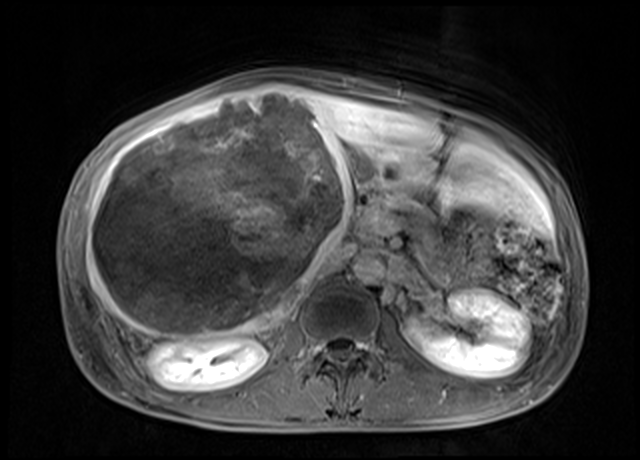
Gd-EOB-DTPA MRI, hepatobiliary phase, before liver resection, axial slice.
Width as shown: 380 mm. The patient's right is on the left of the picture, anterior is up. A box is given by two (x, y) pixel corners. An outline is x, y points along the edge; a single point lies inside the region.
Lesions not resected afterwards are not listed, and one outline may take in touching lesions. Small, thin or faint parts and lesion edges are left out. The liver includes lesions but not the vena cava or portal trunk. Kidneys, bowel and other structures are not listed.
{"liver": "box (86, 84)-(441, 343) and outline (464, 130) (475, 130) (489, 136) (531, 174) (555, 216) (557, 245) (548, 243) (531, 223) (523, 219) (489, 209) (452, 205) (438, 197) (436, 178) (444, 154)", "right paraspinal musculature": "(284, 398)", "left paraspinal musculature": "(402, 398)", "focal liver lesion": "(90, 90)-(345, 337); measuring 167 mm on this slice; darker than the surrounding parenchyma"}